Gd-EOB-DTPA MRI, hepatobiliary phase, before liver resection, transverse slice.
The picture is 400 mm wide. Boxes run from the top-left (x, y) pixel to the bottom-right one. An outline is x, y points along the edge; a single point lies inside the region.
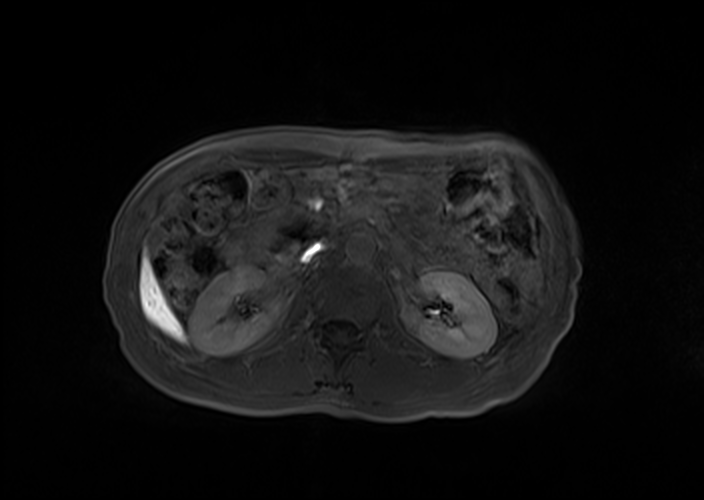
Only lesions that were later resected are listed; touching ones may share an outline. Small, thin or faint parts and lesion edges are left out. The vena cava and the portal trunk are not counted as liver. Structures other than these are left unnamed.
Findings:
- Liver: outline 142,260 149,260 153,279 161,288 161,297 165,300 171,313 179,320 185,339 174,339 171,335 168,335 142,309 142,300 140,299 140,266
- Right back muscle group (paraspinal): (289, 369)
- Left back muscle group (paraspinal): (392, 376)
No lesion that was later resected is cut by this slice.